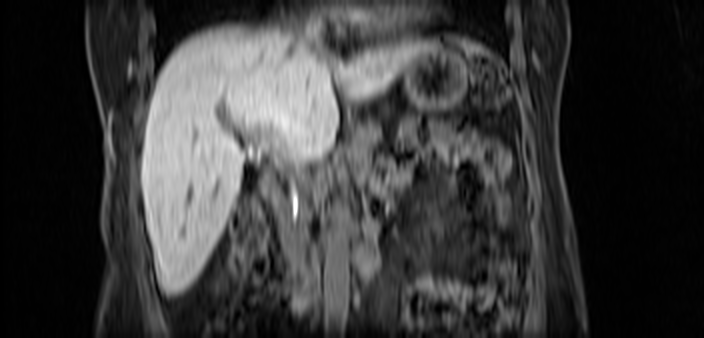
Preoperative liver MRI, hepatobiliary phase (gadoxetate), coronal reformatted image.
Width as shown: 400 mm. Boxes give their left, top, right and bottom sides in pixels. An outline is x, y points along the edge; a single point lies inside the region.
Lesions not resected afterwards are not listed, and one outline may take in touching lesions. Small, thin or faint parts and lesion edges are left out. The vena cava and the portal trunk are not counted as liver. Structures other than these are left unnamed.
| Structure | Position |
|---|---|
| liver | box left=140, top=26, right=339, bottom=300 and point (361, 77) |
No resected lesion lies on this slice.